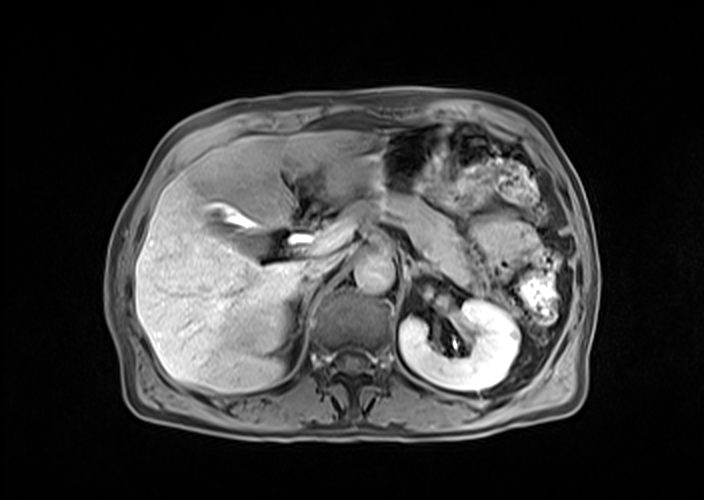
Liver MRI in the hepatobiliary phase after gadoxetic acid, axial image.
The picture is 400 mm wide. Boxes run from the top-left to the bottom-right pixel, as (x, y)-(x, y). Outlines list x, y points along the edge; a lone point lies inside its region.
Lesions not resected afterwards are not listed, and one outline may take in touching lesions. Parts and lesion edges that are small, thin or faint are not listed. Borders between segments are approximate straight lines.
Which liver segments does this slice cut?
Segments III, IV, V and VI.
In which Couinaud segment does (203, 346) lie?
Segment VI.
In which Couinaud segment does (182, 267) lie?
Segment V.
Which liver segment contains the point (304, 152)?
Segment III.